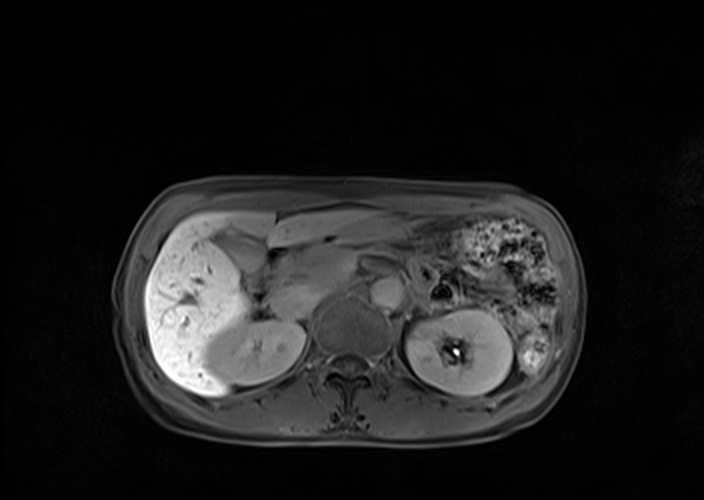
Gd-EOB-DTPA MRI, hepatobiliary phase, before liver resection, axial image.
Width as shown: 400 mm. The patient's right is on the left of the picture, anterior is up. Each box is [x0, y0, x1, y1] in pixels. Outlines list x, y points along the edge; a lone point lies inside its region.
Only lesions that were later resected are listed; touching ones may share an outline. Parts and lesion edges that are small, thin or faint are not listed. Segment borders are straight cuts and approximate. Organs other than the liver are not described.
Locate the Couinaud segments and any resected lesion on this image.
Couinaud segment III lies at outline 358,210 367,210 367,217 362,217 323,237 300,241 299,243 284,243 283,245 268,247 268,236 278,225 278,222 282,220 289,220 300,214 357,212. Couinaud segment IV lies at outline 210,210 271,210 275,214 275,227 267,237 256,237 237,227 228,227 220,233 206,219. Couinaud segment V: outline 194,214 205,214 205,219 219,232 211,234 211,243 239,270 237,285 247,296 247,311 231,327 214,335 205,344 203,355 162,369 154,357 146,327 144,288 176,226. Couinaud segment VI lies at outline 198,356 207,358 207,367 212,376 227,382 227,395 223,397 202,397 199,393 188,391 185,387 178,385 164,373 166,368 193,360.
No resected lesion lies on this slice.